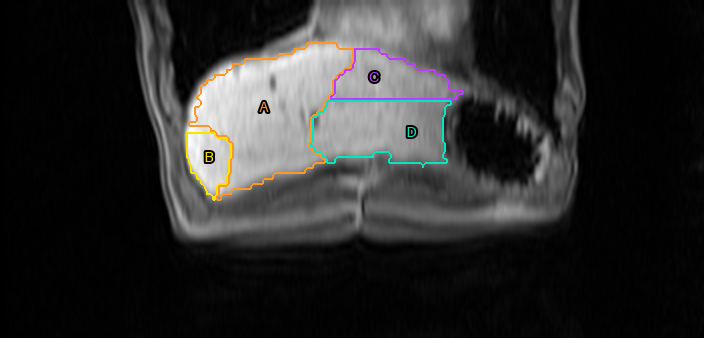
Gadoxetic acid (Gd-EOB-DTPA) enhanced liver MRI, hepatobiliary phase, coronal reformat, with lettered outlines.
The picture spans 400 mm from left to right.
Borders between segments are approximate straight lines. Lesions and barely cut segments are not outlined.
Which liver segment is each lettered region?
A: segment IV
B: segment V
C: segment II
D: segment III